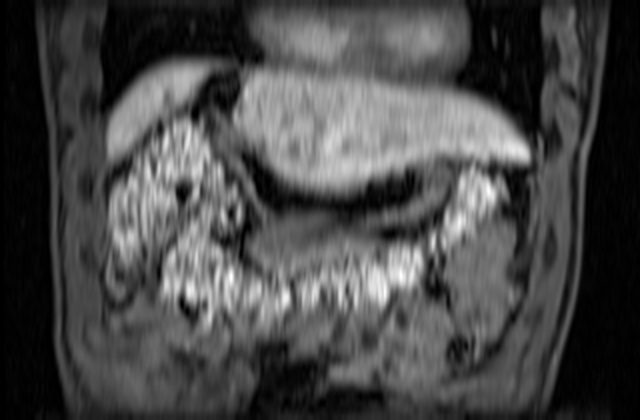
Preoperative liver MRI, hepatobiliary phase (gadoxetate), coronal reconstruction from the axial series.
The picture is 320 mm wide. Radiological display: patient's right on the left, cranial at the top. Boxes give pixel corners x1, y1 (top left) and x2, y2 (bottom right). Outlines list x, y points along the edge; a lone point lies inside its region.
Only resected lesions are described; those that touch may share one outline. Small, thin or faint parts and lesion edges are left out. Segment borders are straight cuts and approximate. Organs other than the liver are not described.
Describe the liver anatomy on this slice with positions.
Segment 2 is seen at outline 303,77 370,77 373,84 402,84 405,91 460,91 463,98 478,98 481,105 490,105 493,112 507,120 515,139 266,139 267,133 280,133 292,117. Segment 3: outline 266,140 520,140 527,159 515,160 512,153 429,153 426,160 407,160 404,167 389,167 386,174 367,174 364,181 289,181 286,174 276,173 268,159. Segment 4: outline 177,63 206,63 207,64 205,75 201,78 201,82 195,85 195,89 189,92 188,97 182,96 182,92 180,89 180,78 176,68 and outline 255,70 298,70 301,78 291,117 285,120 280,132 267,132 265,139 247,139 234,124 246,78 252,77. Segment 8 lies at outline 165,63 175,64 181,92 179,103 172,111 163,111 160,118 151,118 128,146 109,146 110,120 116,106 134,89 139,77 148,77 151,70 162,70. The focal liver lesion is seen at outline 163,84 173,85 173,110 172,111 164,110 164,106 162,103 162,85, in segment 8, measuring 14 mm on this slice, hypointense to the surrounding liver.